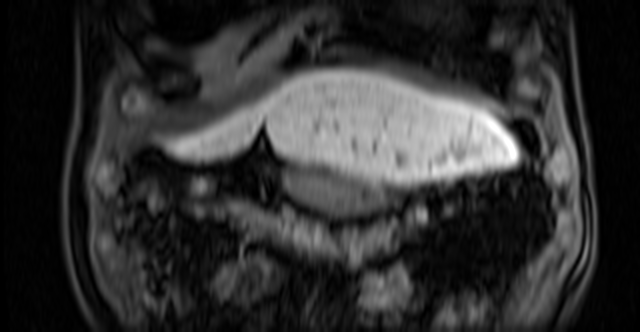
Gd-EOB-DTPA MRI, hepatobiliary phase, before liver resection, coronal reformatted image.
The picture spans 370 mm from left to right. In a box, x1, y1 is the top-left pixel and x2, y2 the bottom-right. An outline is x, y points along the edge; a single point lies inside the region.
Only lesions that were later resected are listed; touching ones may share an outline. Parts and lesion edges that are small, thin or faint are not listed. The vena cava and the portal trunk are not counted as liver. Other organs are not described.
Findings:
- Liver: outline 337,67 387,73 435,99 480,109 513,141 513,164 399,186 397,181 346,175 334,165 287,160 274,149 264,123 251,143 232,155 189,160 176,154 179,140 256,104 298,73 334,73